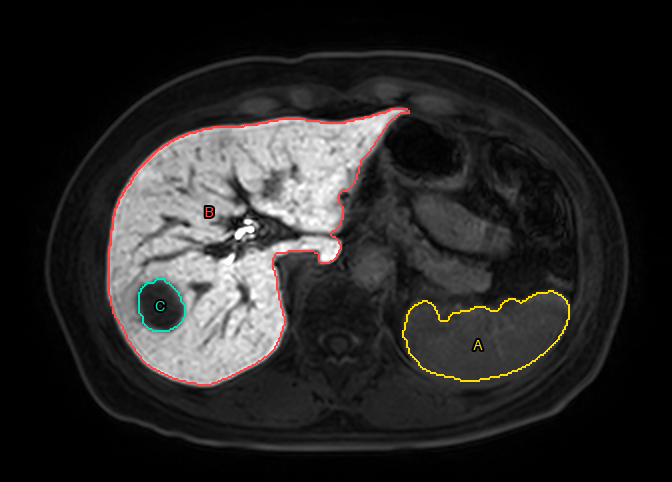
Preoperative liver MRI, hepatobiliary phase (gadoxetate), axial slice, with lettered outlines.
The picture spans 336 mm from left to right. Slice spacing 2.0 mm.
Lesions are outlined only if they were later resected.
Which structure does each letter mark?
A: spleen
B: liver
C: focal liver lesion (later resected)